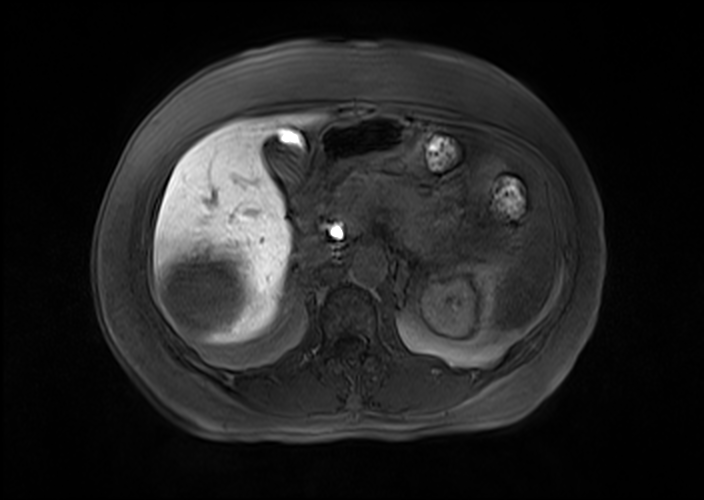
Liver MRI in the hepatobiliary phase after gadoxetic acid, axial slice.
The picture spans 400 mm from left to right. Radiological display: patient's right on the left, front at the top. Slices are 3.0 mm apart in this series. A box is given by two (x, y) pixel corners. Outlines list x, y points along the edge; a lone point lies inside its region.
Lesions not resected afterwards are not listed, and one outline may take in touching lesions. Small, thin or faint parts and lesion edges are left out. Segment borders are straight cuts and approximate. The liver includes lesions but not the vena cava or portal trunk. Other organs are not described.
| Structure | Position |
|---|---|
| liver | (152, 116)-(321, 341) |
| spleen | (494, 216)-(553, 329) |
| right paraspinal muscle group | (236, 368)-(345, 413) |
| left paraspinal muscle group | (411, 385) |
| lesion | (160, 252)-(243, 331); lying in segment VI; measuring 48 mm on this slice; darker than the surrounding parenchyma |